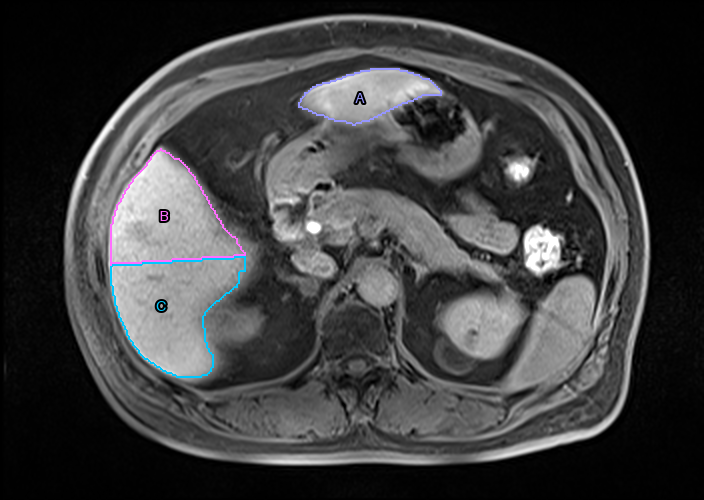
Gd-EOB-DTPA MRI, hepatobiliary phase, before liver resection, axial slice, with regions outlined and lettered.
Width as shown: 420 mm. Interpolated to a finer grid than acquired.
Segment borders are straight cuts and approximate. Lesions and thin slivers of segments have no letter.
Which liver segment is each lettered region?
A: segment III
B: segment V
C: segment VI